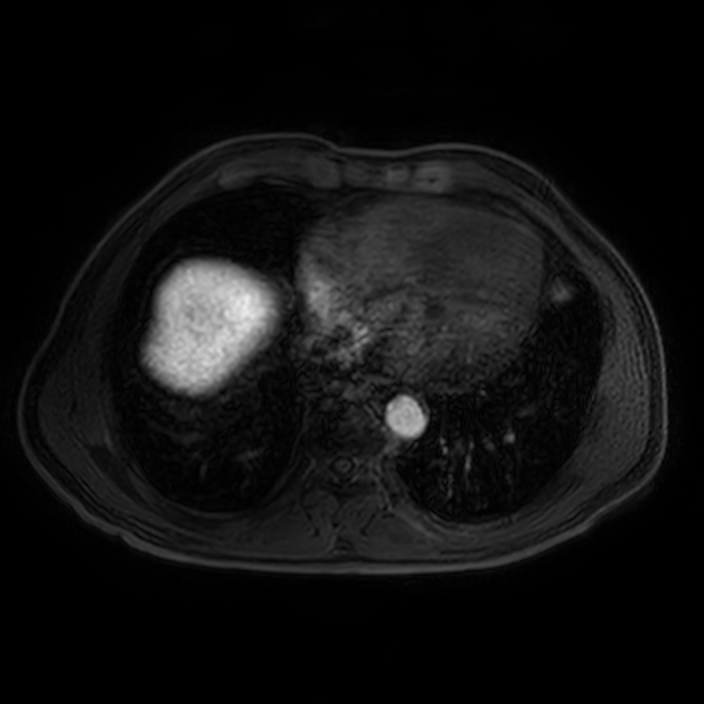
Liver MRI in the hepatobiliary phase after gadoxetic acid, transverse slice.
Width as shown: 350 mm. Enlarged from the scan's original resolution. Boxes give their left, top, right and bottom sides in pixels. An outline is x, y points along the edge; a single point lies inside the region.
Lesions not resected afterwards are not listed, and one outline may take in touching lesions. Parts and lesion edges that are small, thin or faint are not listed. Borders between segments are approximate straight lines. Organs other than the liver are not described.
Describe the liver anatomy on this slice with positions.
Segment IV lies at outline (194, 262) (221, 262) (235, 266) (253, 276) (260, 284) (263, 284) (269, 294) (271, 300) (269, 315) (262, 317) (212, 287) (186, 267). Segment VII: outline (218, 366) (233, 367) (219, 381) (216, 381) (213, 385) (201, 391) (190, 391) (189, 389) (182, 389) (181, 387) (174, 387) (162, 379) (162, 376) (169, 376) (170, 374) (181, 374) (182, 372) (189, 372) (190, 370) (217, 368). Segment VIII occupies outline (180, 268) (191, 270) (224, 296) (265, 318) (261, 341) (243, 361) (169, 375) (158, 375) (150, 367) (146, 348) (156, 321) (158, 296) (168, 278).
This slice passes through no resected lesion.